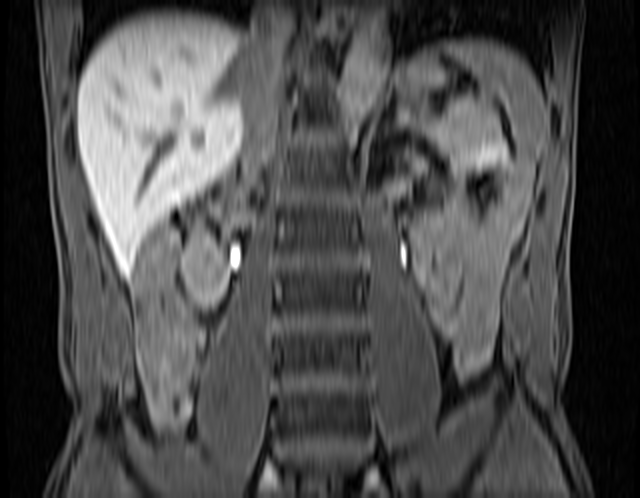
Liver MRI in the hepatobiliary phase after gadoxetic acid, coronal reformatted image.
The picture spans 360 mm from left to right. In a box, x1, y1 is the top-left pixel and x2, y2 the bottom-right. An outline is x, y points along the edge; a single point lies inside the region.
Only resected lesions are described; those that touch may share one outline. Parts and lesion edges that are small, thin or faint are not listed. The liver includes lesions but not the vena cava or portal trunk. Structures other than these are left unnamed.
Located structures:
- Liver: x1=72 y1=12 x2=243 y2=273
- Spleen: outline 441,44 504,44 530,68 547,113 534,167 516,166 520,144 514,141 514,126 502,94 489,92 477,68 461,61 450,49 441,49